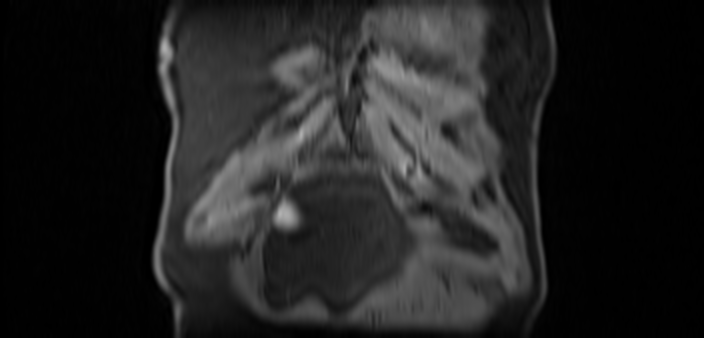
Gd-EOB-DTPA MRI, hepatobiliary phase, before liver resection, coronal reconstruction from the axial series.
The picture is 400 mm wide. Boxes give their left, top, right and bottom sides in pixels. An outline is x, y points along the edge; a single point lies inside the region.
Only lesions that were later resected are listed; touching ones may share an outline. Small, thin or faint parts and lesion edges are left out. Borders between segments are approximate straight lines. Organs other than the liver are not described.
Segment III (left lateral section, inferior) is seen at outline (285, 195) (291, 202) (291, 209) (295, 212) (297, 220) (294, 226) (275, 226) (274, 217) (280, 209).
No resected lesion lies on this slice.